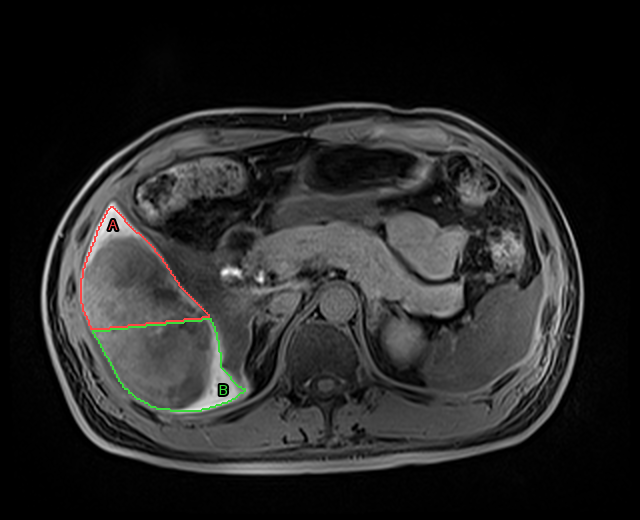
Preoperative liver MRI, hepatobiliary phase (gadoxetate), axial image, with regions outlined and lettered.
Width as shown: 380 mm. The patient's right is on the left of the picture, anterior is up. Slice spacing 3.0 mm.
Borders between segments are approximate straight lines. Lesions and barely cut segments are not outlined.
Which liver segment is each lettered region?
A: segment V
B: segment VI